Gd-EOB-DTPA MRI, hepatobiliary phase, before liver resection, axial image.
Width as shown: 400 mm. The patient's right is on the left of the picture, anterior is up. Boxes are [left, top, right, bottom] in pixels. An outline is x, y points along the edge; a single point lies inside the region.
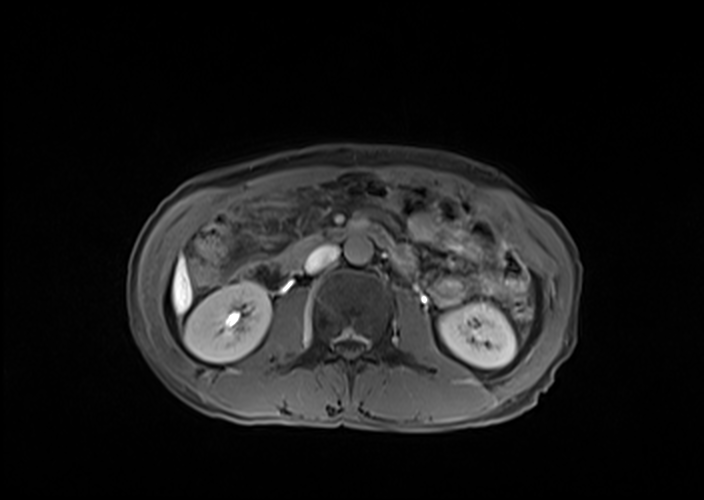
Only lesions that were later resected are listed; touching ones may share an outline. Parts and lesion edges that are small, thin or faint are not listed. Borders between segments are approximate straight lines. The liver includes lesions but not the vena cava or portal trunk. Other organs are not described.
The liver is seen at outline 178,256 185,256 185,271 189,276 189,287 191,288 191,305 185,310 185,313 176,313 176,304 174,303 174,278 176,277. The right paraspinal muscle group (erector spinae) occupies outline 326,368 343,376 343,393 337,405 326,407 325,415 319,417 292,413 285,407 273,411 242,409 214,397 204,387 206,378 215,378 224,372 285,376 298,370 319,374. Left paraspinal muscle group (erector spinae): outline 372,368 386,372 407,370 430,380 477,384 489,392 489,399 477,409 453,417 388,419 372,415 364,411 354,397 354,380.